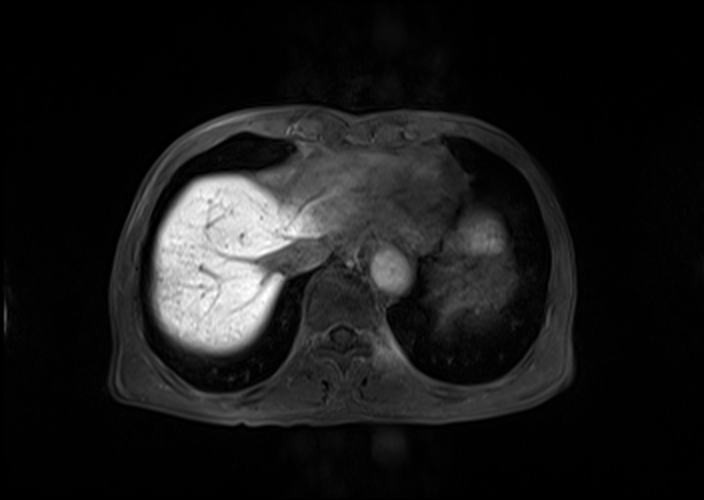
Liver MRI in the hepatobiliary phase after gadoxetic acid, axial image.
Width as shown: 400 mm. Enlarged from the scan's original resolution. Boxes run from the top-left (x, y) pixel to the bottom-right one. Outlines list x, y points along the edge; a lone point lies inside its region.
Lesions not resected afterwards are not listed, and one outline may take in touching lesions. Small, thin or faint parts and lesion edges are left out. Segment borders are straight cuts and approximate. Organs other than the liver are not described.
Segment IV is seen at outline 218,174 245,178 267,188 276,200 309,214 319,226 319,235 282,243 196,181. Segment VII is seen at outline 274,266 281,270 281,279 263,321 245,343 233,349 202,349 174,339 162,327 154,307 154,296. Segment VIII is seen at outline 194,182 279,240 283,249 275,254 273,267 176,287 154,295 158,230 176,198.